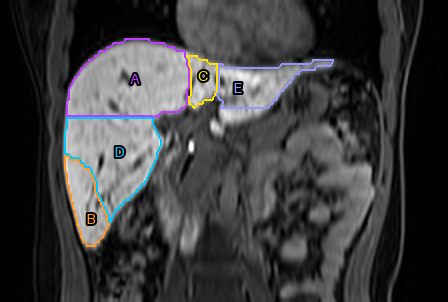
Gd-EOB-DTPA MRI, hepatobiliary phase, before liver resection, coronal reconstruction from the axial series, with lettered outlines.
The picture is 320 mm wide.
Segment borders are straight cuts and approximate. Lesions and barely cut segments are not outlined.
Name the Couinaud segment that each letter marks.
A: segment 8
B: segment 6
C: segment 4
D: segment 5
E: segment 2